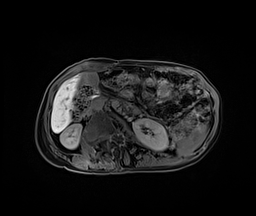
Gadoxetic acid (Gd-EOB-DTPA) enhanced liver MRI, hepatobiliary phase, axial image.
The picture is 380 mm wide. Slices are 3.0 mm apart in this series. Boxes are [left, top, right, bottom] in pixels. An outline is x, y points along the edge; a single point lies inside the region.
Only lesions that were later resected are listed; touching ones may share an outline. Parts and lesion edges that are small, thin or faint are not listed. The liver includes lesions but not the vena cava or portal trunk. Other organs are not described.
The liver is seen at outline 75,76 78,78 75,85 74,92 71,97 71,106 68,110 69,122 60,131 55,132 51,125 51,117 56,94 64,82. The spleen occupies outline 200,123 203,123 207,126 207,133 205,138 192,151 183,156 178,156 177,143 180,140 189,136 193,129. The paraspinal muscle group lies at outline 87,154 92,163 97,163 103,154 108,154 113,159 112,160 115,163 115,167 109,170 95,169 90,167 89,167 87,170 82,170 73,166 72,158 75,155 and outline 125,150 127,150 127,153 129,156 129,164 128,165 125,165 123,162 and outline 148,151 150,151 150,154 156,158 180,158 180,159 171,164 135,167 139,161 135,157 136,157 140,152 142,152 143,155.
No lesion that was later resected is cut by this slice.